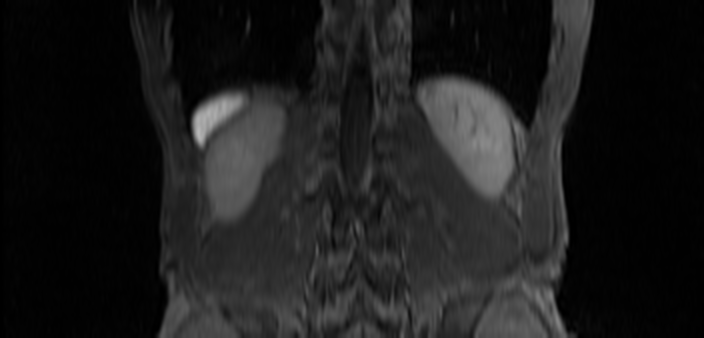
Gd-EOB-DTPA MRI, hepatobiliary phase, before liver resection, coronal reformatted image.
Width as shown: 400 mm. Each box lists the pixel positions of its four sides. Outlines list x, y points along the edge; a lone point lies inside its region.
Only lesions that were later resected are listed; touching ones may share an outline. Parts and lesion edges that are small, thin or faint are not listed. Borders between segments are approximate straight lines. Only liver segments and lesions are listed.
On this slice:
- S7: (213, 111)
No resected lesion lies on this slice.